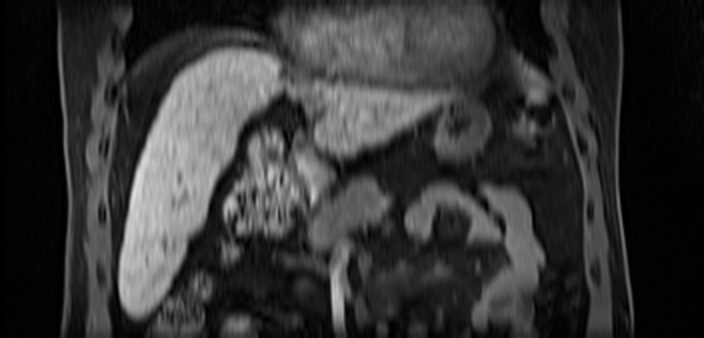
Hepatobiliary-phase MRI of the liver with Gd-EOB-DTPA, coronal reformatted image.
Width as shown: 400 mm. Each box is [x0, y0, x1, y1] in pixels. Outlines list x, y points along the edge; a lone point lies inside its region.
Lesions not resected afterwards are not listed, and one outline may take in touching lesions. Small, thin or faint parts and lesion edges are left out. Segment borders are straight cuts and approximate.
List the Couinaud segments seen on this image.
Segments 2, 3, 4, 5 and 8.
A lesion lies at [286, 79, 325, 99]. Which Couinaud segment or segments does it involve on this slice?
Segment 4, extending into segment 2.
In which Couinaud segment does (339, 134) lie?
Segment 3.
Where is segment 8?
Outline 214,48 249,48 257,53 257,67 263,72 253,85 261,96 253,101 253,109 244,115 227,115 221,130 209,131 206,137 146,136 170,85 183,69 197,58 208,58.